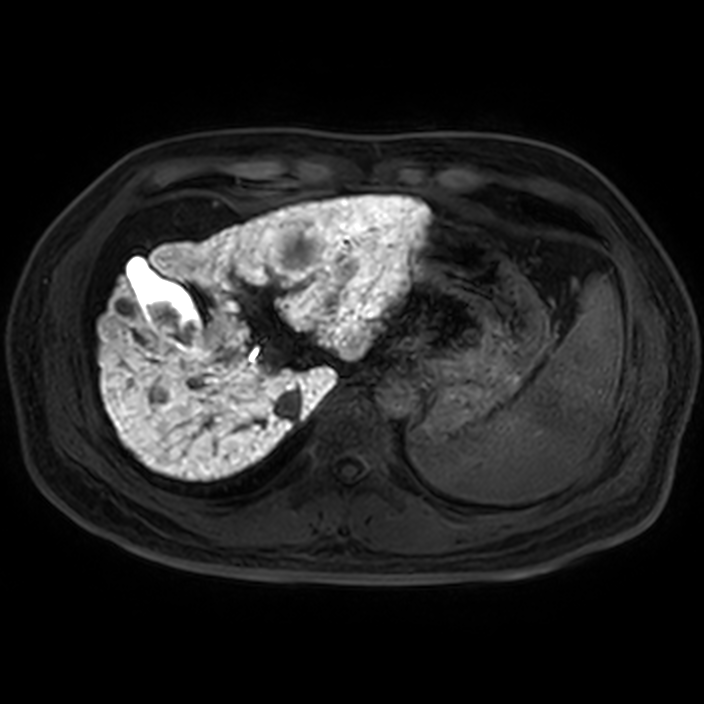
Preoperative liver MRI, hepatobiliary phase (gadoxetate), axial slice.
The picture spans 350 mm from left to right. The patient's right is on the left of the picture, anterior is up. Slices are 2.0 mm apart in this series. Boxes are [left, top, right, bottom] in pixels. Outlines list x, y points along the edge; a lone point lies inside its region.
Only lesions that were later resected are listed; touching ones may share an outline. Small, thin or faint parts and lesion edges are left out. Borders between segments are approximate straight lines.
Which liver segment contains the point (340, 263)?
Segment 3.
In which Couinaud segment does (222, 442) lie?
Segment 7.
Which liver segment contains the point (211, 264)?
Segment 4.
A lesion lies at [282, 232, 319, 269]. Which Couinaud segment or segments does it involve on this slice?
Segment 3.
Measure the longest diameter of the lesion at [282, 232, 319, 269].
About 21 mm.
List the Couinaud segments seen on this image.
Segments 1, 3, 4, 7 and 8.